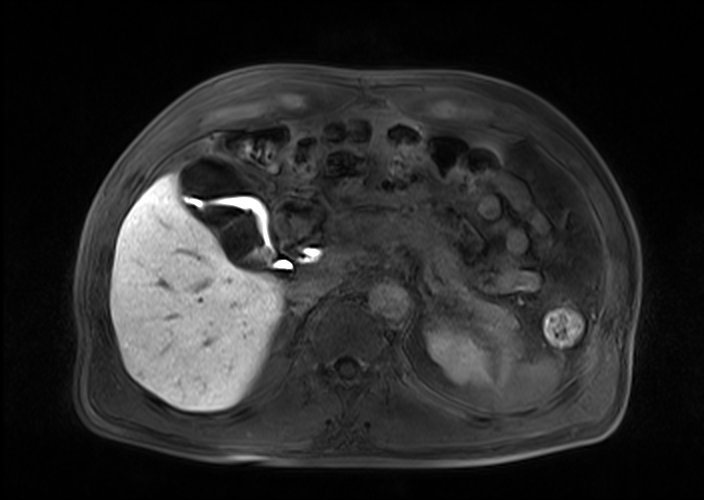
Gadoxetic acid (Gd-EOB-DTPA) enhanced liver MRI, hepatobiliary phase, transverse slice.
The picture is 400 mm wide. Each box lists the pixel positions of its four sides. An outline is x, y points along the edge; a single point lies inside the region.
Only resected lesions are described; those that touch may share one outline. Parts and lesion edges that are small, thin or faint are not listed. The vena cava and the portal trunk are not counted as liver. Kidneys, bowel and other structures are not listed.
{"liver": "left=110, top=176, right=279, bottom=411", "spleen": "left=502, top=364, right=555, bottom=409"}